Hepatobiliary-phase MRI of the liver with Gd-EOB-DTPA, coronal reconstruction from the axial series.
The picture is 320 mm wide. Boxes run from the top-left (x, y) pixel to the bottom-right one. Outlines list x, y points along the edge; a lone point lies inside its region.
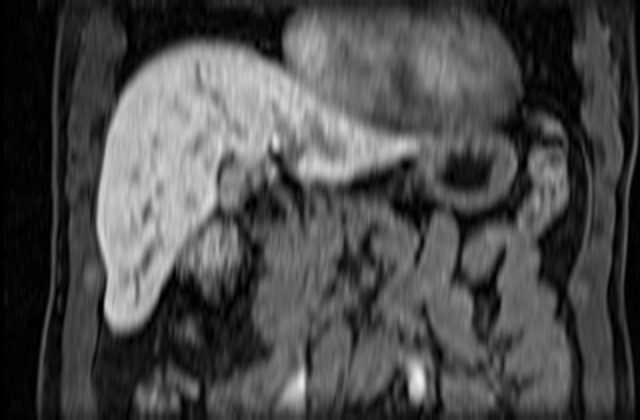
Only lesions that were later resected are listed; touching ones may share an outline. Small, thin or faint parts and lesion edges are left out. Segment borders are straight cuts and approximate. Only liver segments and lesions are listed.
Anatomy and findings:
- Couinaud segment II: outline 317,104 334,105 343,119 356,119 359,126 378,126 381,133 424,133 425,138 415,141 414,153 299,153 298,141 312,131 312,106
- Couinaud segment III: outline 303,154 396,154 397,159 381,160 378,167 363,167 360,174 347,174 344,181 291,181 290,162 300,161
- Couinaud segment IV: outline 249,55 272,63 289,91 306,91 317,99 311,106 311,131 297,141 297,152 287,153 284,160 280,153 238,159 242,148 232,120 240,113 232,99 242,82 242,57
- Couinaud segment V: outline 239,146 236,160 217,162 215,215 175,253 173,271 147,320 138,328 109,328 102,313 108,274 96,229 104,147
- Couinaud segment VIII: outline 187,42 236,42 239,49 249,50 241,57 241,82 231,99 239,113 231,120 239,145 103,146 104,127 126,85 155,56 170,56
No lesion that was later resected is cut by this slice.